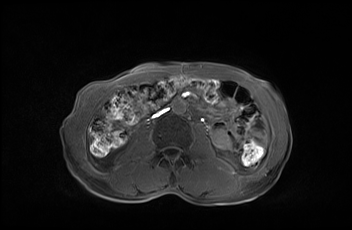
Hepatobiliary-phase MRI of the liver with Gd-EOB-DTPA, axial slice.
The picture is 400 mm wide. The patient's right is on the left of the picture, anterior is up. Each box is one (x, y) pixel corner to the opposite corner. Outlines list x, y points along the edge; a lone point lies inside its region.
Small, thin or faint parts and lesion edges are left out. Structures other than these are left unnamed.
The right paraspinal muscle group is seen at (147, 180). The left paraspinal muscle group lies at (179, 163) to (235, 195).